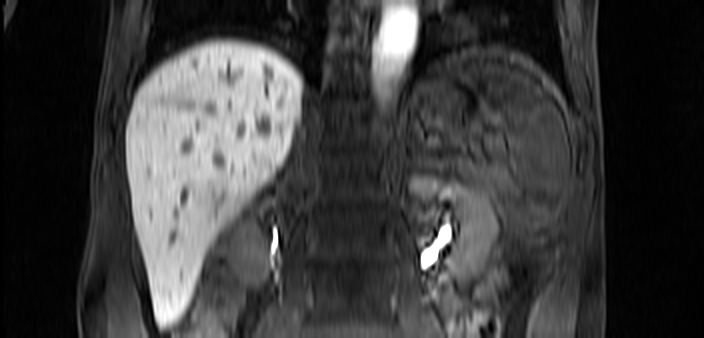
Hepatobiliary-phase MRI of the liver with Gd-EOB-DTPA, coronal reformat.
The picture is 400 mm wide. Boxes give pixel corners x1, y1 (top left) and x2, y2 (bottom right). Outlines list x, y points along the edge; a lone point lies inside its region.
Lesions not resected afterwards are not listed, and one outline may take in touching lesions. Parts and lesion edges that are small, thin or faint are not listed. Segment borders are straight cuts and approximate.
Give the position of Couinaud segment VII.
Outline 213,37 266,42 295,64 301,80 301,120 295,122 293,135 126,136 130,107 146,75 173,53 182,53 195,42 210,42.
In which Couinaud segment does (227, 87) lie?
Couinaud segment VII.
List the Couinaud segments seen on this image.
Couinaud segments VI and VII.
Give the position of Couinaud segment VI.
Outline 126,137 289,138 287,157 278,168 269,170 271,178 239,205 232,216 226,216 223,225 217,228 213,241 203,254 191,299 183,315 166,332 160,331 154,315 148,270 134,225.